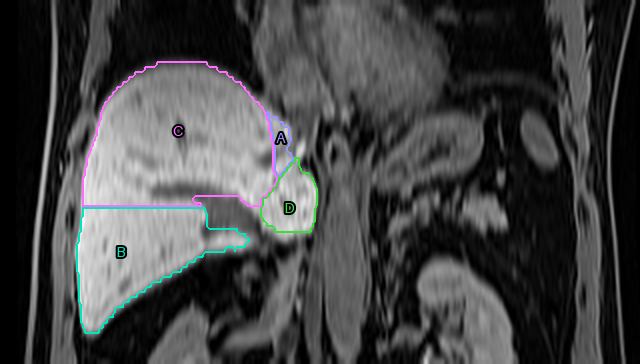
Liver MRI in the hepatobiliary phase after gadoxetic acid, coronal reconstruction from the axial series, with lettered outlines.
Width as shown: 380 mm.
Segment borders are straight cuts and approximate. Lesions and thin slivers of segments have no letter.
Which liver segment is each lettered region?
A: segment IV
B: segment V
C: segment VIII
D: segment I